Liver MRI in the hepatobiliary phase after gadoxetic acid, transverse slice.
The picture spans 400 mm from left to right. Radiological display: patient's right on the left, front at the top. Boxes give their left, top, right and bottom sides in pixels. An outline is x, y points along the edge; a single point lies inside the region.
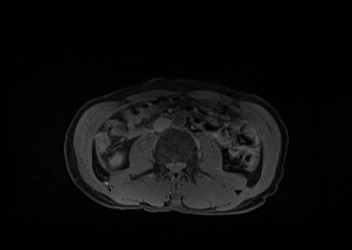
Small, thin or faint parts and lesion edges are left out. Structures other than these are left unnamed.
The right paraspinal musculature occupies outline (145, 178) (152, 178) (155, 182) (168, 182) (168, 198) (163, 201) (161, 205) (153, 205) (145, 201) (124, 202) (111, 194) (111, 190) (115, 187) (130, 184). The left paraspinal musculature lies at outline (203, 176) (208, 178) (213, 183) (234, 192) (237, 197) (232, 202) (225, 203) (221, 206) (192, 207) (186, 205) (183, 202) (183, 195) (181, 191) (182, 185) (184, 183) (194, 185) (196, 180).